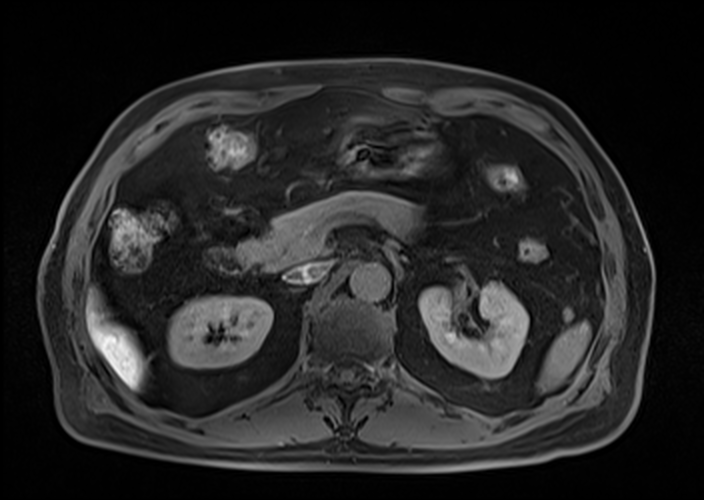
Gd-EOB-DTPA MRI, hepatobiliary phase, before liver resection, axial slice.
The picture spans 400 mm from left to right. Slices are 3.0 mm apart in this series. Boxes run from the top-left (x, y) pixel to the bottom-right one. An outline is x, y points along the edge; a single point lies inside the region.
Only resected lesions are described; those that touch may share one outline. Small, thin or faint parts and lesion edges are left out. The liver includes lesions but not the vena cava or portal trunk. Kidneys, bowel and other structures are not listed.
On this slice:
- Liver: outline 92,290 101,292 109,321 127,330 145,360 147,375 137,391 130,391 118,379 110,362 96,349 86,321 86,296
- Spleen: (542, 330) to (583, 383)
- Right paraspinal musculature: (208, 394) to (339, 445)
- Left paraspinal musculature: (352, 392) to (485, 447)
No lesion that was later resected is cut by this slice.